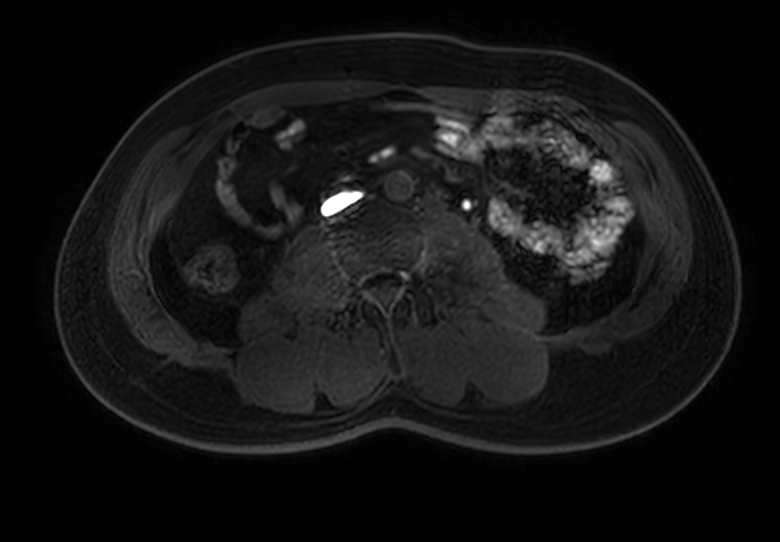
Liver MRI in the hepatobiliary phase after gadoxetic acid, transverse slice.
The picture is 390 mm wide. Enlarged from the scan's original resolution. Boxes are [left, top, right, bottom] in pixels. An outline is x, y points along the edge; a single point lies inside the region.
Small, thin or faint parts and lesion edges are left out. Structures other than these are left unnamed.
Right back muscle group (paraspinal): [238, 326, 385, 411]. The left back muscle group (paraspinal) occupies [400, 308, 547, 405].